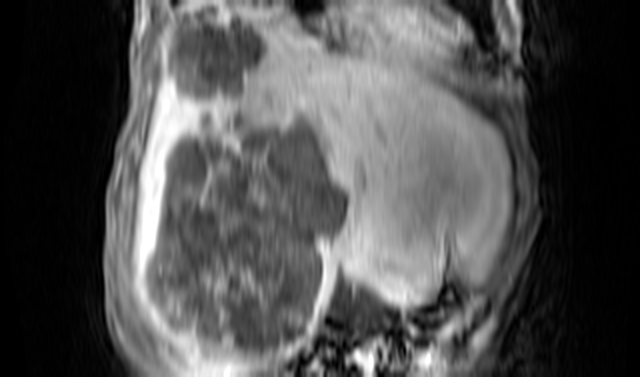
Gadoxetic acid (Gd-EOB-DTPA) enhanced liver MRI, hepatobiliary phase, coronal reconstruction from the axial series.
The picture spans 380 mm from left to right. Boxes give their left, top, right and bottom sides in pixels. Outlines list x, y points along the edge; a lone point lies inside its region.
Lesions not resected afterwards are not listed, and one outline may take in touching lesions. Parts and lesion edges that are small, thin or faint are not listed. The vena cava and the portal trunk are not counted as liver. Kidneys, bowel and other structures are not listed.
The liver is seen at left=132, top=0, right=513, bottom=376. The lesion lies at left=142, top=106, right=347, bottom=376 and left=158, top=0, right=313, bottom=99, longest diameter 165 mm here (largest piece), hypointense to the surrounding liver.